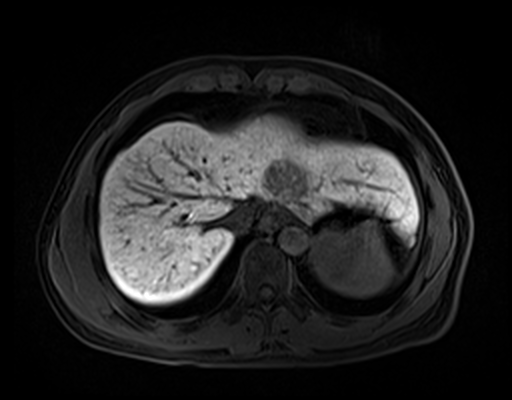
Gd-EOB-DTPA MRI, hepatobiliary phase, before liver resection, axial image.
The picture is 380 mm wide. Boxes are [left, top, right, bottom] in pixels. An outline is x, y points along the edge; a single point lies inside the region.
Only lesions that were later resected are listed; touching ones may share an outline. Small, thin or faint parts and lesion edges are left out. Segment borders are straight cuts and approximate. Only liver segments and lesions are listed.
{"S2": "outline 264,116 287,120 314,142 369,146 389,154 405,172 415,200 417,221 411,235 404,237 398,231 379,195 359,203 334,201 311,219 304,219 285,201 248,195 232,132", "S4": "outline 170,122 195,124 214,134 231,134 237,148 247,195 232,199 229,203 202,195 130,149 144,134", "S7": "outline 188,226 201,226 204,230 221,228 231,234 231,245 225,255 191,289 167,301 142,301 128,295 116,283 108,271 104,250 115,250 165,238", "S8": "outline 126,150 139,154 194,192 229,204 229,209 215,219 199,225 188,225 165,237 115,249 102,249 102,184 116,156", "lesion": "outline 280,160 291,160 294,166 299,166 307,172 309,189 305,195 278,197 266,191 262,185 262,170 268,164; located in S2; measuring 38 mm on this slice; darker than the surrounding parenchyma"}